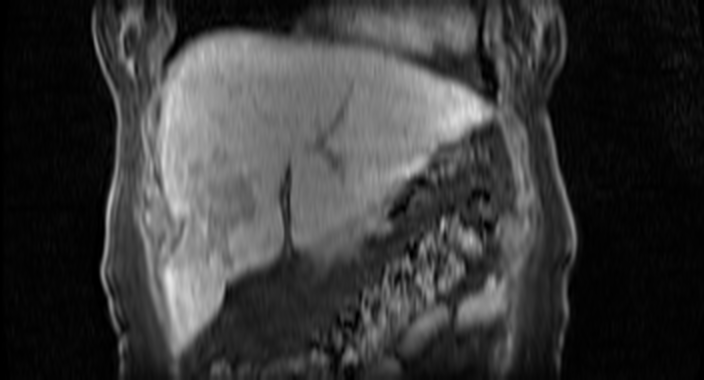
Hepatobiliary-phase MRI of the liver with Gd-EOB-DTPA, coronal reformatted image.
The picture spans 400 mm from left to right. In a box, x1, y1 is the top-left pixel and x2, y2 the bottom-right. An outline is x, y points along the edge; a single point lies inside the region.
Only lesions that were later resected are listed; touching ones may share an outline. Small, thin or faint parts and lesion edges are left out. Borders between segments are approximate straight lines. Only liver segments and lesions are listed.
{"segment II": "x1=314 y1=48 x2=489 y2=158", "segment III": "x1=290 y1=158 x2=425 y2=247", "segment IV": "outline 223,32 250,32 285,48 327,48 337,72 323,135 297,172 281,180 283,241 275,262 245,268 221,295 208,273 208,223 188,149 194,106 204,106 220,83", "segment V": "outline 162,164 189,164 207,223 207,273 223,296 219,315 197,328 184,353 172,352 160,270 166,259 176,257 186,228 172,220", "segment VIII": "outline 203,37 217,37 219,83 204,105 193,106 187,149 191,162 161,163 162,138 158,128 162,120 162,85 182,56 182,48 189,42 200,42", "hepatic lesion": "x1=170 y1=153 x2=261 y2=288; in segment IV with extension into segment V; measuring 80 mm on this slice"}